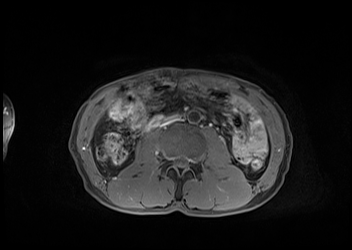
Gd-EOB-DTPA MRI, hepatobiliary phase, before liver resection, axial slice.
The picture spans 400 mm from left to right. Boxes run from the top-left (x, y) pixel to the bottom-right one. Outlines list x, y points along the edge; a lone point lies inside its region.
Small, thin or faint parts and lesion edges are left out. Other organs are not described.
Findings:
- Right paraspinal muscle group (erector spinae): outline 152,167 157,171 155,177 159,181 168,180 172,183 172,196 169,202 164,205 153,206 125,205 119,203 112,197 109,191 112,183 135,179 148,168
- Left paraspinal muscle group (erector spinae): outline 204,168 215,175 218,179 242,182 249,188 247,199 238,206 218,210 213,210 212,207 199,208 189,206 185,199 184,186 191,180 201,182 201,174